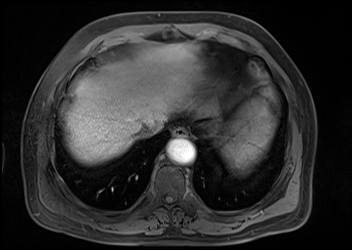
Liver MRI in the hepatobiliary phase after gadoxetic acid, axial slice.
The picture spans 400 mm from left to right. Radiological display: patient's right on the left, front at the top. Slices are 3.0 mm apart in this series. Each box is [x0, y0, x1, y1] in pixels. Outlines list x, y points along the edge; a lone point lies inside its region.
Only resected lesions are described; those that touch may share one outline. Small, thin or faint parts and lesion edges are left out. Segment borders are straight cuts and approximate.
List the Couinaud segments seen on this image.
S2, S4, S7 and S8.
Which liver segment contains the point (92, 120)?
S8.